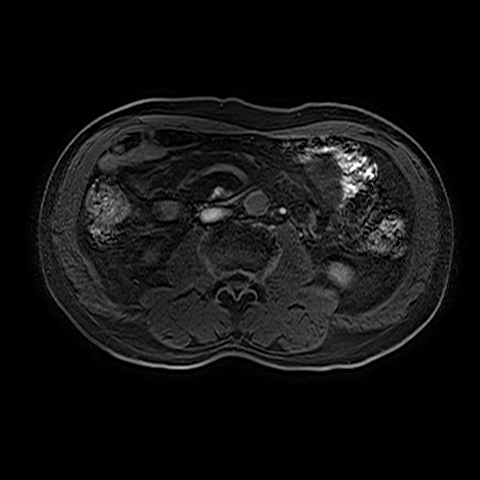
Liver MRI in the hepatobiliary phase after gadoxetic acid, transverse slice.
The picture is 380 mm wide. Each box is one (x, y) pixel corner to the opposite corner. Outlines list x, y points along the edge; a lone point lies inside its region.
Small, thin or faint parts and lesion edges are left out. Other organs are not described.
{"right paraspinal muscle group (erector spinae)": "outline 192,292 197,293 205,302 213,297 228,311 230,332 212,341 201,341 191,337 181,346 168,344 149,329 148,316", "left paraspinal muscle group (erector spinae)": "outline 284,296 301,301 326,321 326,332 314,347 302,352 280,352 273,344 260,345 242,330 241,321 247,309"}